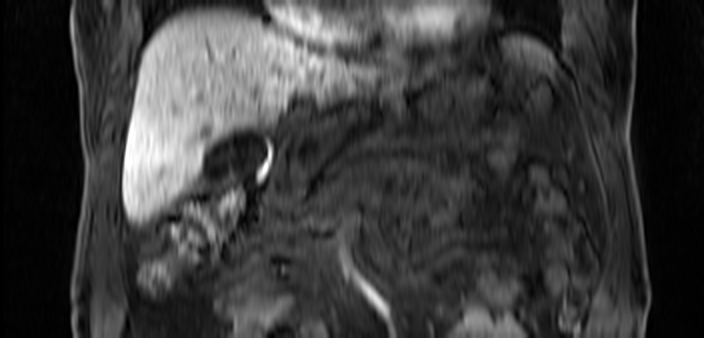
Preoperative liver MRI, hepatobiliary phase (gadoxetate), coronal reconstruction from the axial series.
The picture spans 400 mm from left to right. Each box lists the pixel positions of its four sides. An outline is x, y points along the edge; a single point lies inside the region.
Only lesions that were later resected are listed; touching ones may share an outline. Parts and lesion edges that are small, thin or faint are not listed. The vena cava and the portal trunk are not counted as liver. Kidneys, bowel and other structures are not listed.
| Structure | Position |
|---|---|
| liver | outline (180, 11) (237, 11) (239, 16) (258, 21) (267, 32) (286, 37) (313, 58) (368, 63) (375, 77) (350, 94) (297, 94) (273, 120) (241, 120) (207, 143) (192, 184) (148, 216) (129, 216) (122, 175) (140, 64) (160, 27) |
No resected lesion lies on this slice.